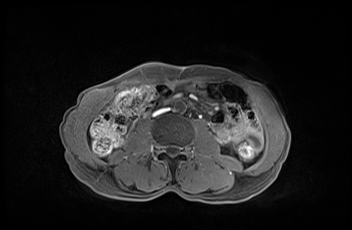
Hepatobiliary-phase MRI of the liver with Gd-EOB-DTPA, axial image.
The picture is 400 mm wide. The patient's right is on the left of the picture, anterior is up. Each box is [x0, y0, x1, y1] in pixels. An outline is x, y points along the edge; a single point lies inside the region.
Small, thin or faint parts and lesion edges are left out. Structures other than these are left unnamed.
{"right paraspinal musculature": "outline 122,161 137,164 149,170 152,161 161,164 166,174 164,178 161,177 159,179 164,180 165,183 155,190 144,190 139,188 136,184 126,184 118,179 116,175 116,169", "left paraspinal musculature": "outline 188,161 192,162 195,170 202,165 219,165 231,174 232,180 226,187 219,189 210,188 208,186 199,191 186,190 180,186 178,175 182,165"}